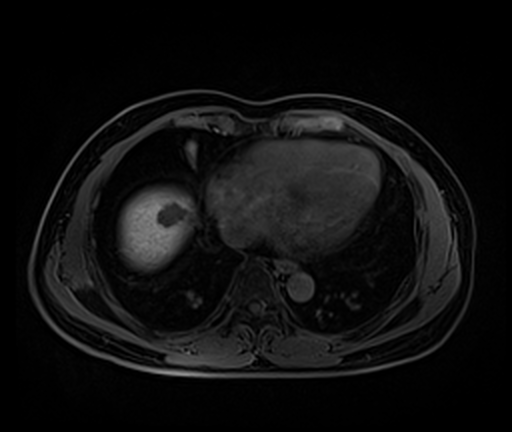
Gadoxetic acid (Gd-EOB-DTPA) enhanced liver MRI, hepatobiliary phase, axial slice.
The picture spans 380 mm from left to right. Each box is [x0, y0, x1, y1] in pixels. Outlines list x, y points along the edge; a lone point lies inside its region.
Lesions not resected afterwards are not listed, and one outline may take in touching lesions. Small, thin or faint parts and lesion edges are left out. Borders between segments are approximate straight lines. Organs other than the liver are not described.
Located structures:
- Couinaud segment IV: outline 154,190 171,190 172,192 183,196 189,204 189,215 184,215 183,213 180,213 179,211 156,201 155,199 150,199 149,197 142,195 149,194
- Couinaud segment VII: outline 166,254 169,255 161,263 152,265 151,267 142,267 141,265 136,265 134,263 134,260 143,260 144,258 153,258 154,256 165,256
- Couinaud segment VIII: outline 138,196 155,200 187,216 187,231 181,243 171,253 133,261 124,253 122,216
- Lesion: [156, 204, 187, 227]; located in Couinaud segment VIII, partly also Couinaud segment IV; measuring 25 mm on this slice; hypointense relative to the liver